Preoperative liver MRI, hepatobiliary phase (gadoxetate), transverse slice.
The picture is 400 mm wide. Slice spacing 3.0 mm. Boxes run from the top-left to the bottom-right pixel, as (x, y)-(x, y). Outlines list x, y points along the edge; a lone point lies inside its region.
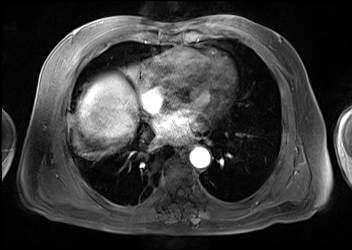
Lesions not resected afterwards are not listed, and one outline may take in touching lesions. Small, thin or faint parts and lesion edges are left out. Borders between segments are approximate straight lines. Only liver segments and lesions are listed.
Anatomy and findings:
- S8: (107, 111)